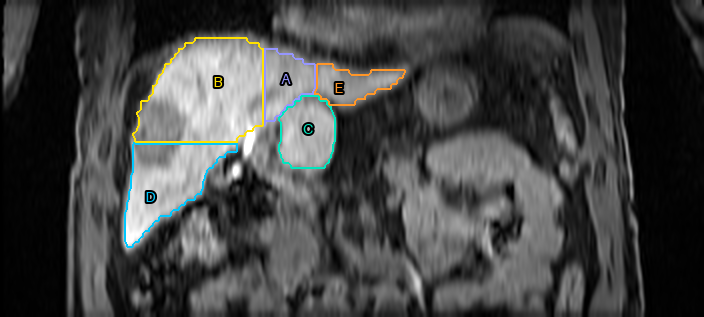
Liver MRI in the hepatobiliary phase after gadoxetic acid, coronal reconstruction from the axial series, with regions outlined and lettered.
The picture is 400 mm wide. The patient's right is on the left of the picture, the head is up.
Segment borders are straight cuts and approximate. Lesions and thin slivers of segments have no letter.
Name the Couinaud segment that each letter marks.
A: segment IV
B: segment VIII
C: segment I
D: segment V
E: segment II